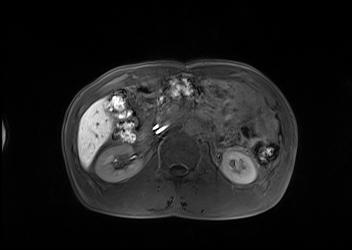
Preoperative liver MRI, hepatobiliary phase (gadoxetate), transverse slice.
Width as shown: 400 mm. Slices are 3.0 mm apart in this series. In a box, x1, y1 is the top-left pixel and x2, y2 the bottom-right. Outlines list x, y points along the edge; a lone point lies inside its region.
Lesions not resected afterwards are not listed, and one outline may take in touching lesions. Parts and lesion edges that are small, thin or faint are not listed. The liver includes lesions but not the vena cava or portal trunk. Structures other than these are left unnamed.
Liver: outline 101,98 106,99 103,102 103,109 110,119 111,129 107,141 98,150 90,162 88,169 86,170 83,168 78,157 77,135 79,121 88,108. The right paraspinal muscle group (erector spinae) occupies outline 164,181 172,184 173,193 170,199 166,201 165,206 159,209 123,209 108,202 104,194 110,191 124,189 137,182 161,183. The left paraspinal muscle group (erector spinae) is seen at outline 183,183 220,184 236,190 250,191 255,193 255,195 250,202 240,210 218,213 207,212 203,209 195,211 187,208 186,203 182,200 180,190.